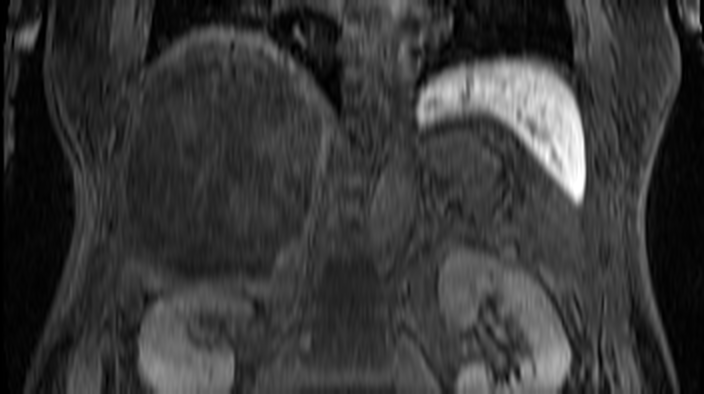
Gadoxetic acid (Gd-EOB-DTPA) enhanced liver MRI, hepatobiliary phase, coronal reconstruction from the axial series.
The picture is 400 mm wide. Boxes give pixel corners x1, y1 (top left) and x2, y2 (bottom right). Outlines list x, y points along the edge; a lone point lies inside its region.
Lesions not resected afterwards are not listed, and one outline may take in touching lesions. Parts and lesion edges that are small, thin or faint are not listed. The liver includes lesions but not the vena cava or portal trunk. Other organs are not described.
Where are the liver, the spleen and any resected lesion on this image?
The liver lies at outline 199,25 266,31 311,81 325,112 319,161 323,177 311,204 311,226 299,250 285,253 287,275 275,276 266,288 153,288 160,281 158,272 132,263 134,241 130,229 120,226 118,180 136,93 146,84 156,56 and outline 511,55 540,55 551,68 559,69 559,78 575,93 585,143 585,195 578,208 532,158 510,124 499,122 486,110 463,110 460,116 441,116 438,122 414,121 420,93 441,74 450,74 453,68 476,68 479,62 508,62. Spleen: outline 521,179 550,179 563,201 573,204 579,229 577,250 583,253 582,258 565,258 562,251 554,250 552,241 546,238 544,210 534,186 521,184. The lesion occupies outline 205,37 250,37 251,47 263,55 282,55 321,112 323,177 317,180 299,244 281,253 279,275 266,288 161,282 156,260 130,238 132,229 124,220 122,173 148,75 167,55, longest diameter 148 mm here.